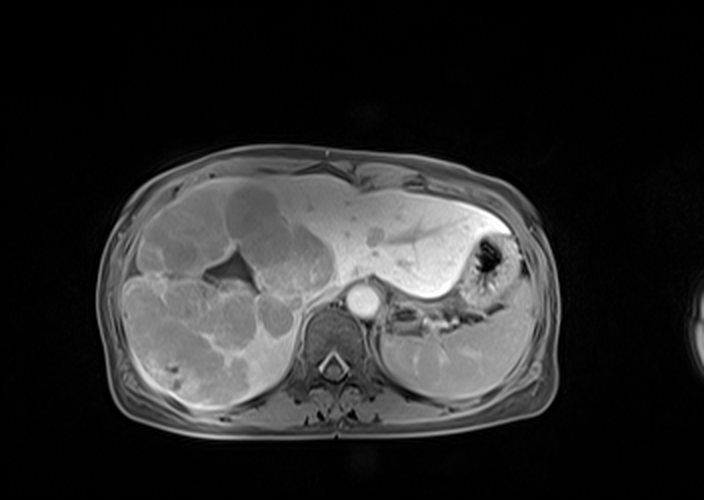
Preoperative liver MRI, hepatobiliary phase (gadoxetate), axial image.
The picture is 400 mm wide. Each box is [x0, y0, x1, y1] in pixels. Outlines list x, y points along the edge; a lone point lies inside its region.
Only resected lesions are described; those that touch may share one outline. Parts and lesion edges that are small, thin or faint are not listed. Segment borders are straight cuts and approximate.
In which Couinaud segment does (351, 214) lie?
Segment IV.
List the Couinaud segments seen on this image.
Segments I, II, IV, VII and VIII.
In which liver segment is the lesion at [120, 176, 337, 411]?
Segments VII and VIII.
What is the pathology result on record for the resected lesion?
Hepatocellular carcinoma.